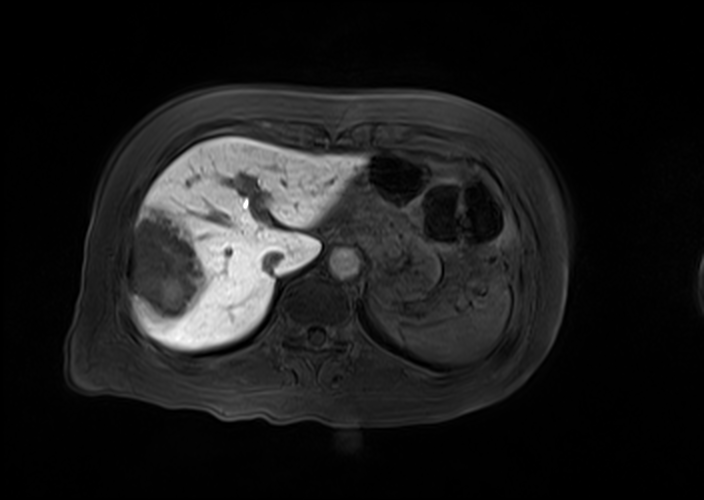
Gd-EOB-DTPA MRI, hepatobiliary phase, before liver resection, axial slice.
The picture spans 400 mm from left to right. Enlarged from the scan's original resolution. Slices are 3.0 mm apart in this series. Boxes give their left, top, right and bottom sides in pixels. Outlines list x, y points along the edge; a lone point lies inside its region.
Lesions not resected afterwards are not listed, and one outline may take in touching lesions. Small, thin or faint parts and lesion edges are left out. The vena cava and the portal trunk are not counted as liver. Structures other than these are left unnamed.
The liver lies at outline (220, 136) (249, 136) (314, 156) (365, 156) (365, 163) (327, 213) (305, 227) (280, 223) (262, 184) (253, 177) (245, 180) (241, 193) (254, 218) (268, 228) (313, 236) (321, 249) (281, 275) (274, 266) (282, 254) (268, 249) (263, 265) (275, 281) (255, 325) (223, 345) (184, 349) (154, 337) (130, 303) (132, 230) (164, 170) (188, 150). Spleen: outline (498, 292) (507, 294) (503, 321) (485, 345) (474, 349) (471, 355) (432, 355) (406, 339) (408, 326) (461, 322) (462, 318) (477, 314) (488, 298). The hepatic lesion lies at outline (154, 214) (163, 214) (173, 222) (193, 246) (207, 274) (205, 283) (179, 317) (156, 315) (134, 291) (136, 224) (140, 218), measuring 61 mm on this slice, hypointense relative to the liver.